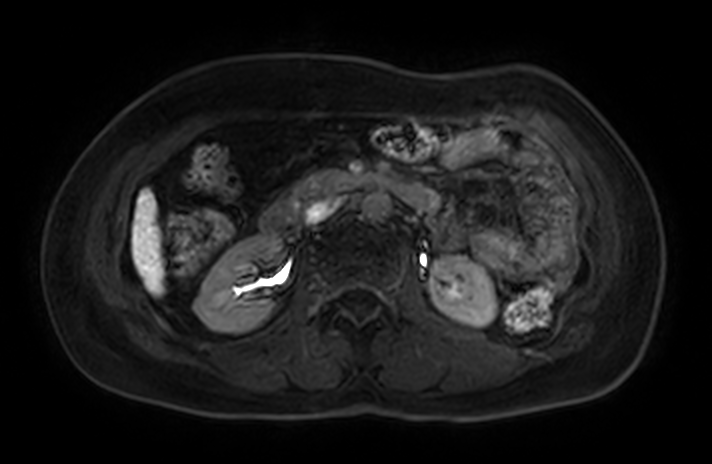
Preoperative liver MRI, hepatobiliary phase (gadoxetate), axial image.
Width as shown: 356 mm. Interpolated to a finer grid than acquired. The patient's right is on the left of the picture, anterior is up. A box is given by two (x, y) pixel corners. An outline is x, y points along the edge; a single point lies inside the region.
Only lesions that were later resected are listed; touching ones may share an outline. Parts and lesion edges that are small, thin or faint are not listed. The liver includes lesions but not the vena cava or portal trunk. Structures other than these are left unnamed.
The liver is seen at (132, 190)-(161, 291). The right paraspinal muscle group (erector spinae) occupies (212, 328)-(357, 391). The left paraspinal muscle group (erector spinae) is seen at (376, 326)-(519, 391).
This slice passes through no resected lesion.